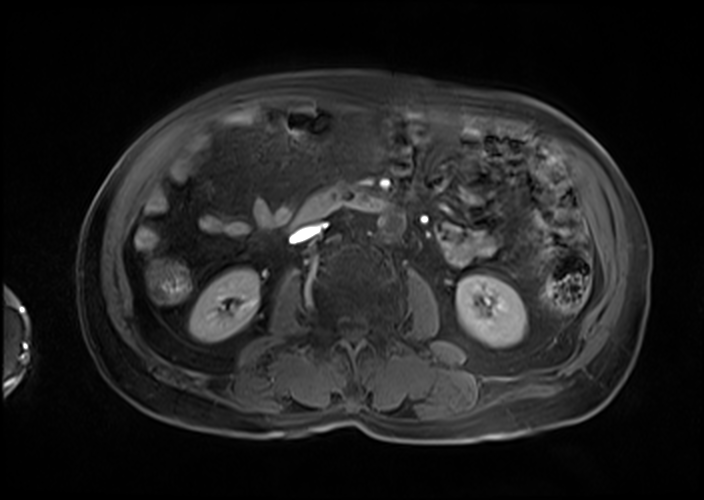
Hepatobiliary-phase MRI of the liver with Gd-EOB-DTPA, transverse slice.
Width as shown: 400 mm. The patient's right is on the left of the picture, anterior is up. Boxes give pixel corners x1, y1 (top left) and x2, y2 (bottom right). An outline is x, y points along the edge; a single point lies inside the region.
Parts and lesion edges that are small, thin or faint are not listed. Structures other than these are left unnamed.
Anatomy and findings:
- Right paraspinal muscle group (erector spinae): x1=236 y1=354 x2=345 y2=409
- Left paraspinal muscle group (erector spinae): x1=366 y1=352 x2=477 y2=417